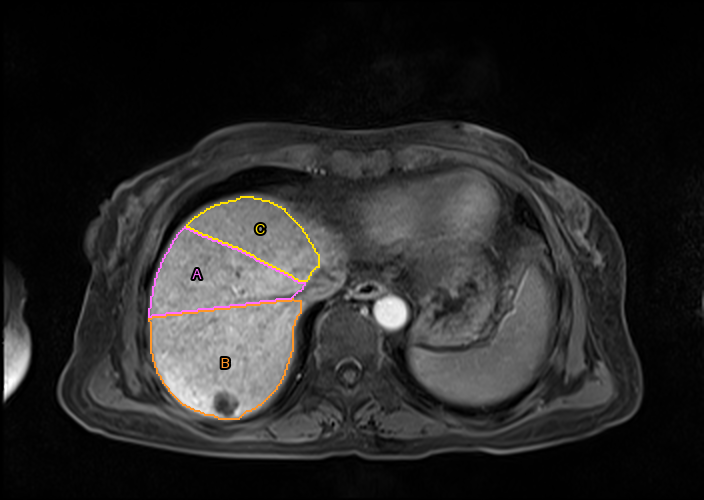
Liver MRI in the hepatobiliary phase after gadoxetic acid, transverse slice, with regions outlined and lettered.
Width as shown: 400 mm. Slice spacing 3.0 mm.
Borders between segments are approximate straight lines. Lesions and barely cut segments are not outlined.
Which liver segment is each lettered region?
A: Couinaud segment VIII
B: Couinaud segment VII
C: Couinaud segment IV